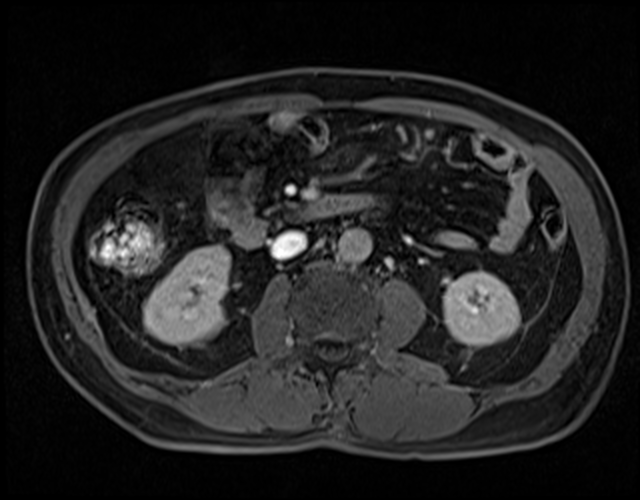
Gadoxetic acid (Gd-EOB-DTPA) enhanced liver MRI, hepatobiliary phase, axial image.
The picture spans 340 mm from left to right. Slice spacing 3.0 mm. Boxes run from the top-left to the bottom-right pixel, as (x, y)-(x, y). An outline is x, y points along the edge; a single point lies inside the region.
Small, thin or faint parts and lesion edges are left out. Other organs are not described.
Right back muscle group (paraspinal): outline (272, 374) (284, 378) (295, 376) (315, 384) (321, 396) (321, 413) (311, 416) (313, 425) (307, 431) (276, 433) (266, 427) (255, 433) (238, 433) (200, 419) (186, 403) (186, 396) (194, 390) (230, 382) (243, 386) (254, 376). The left back muscle group (paraspinal) is seen at outline (346, 374) (368, 378) (395, 374) (416, 382) (453, 386) (469, 396) (471, 409) (459, 425) (443, 433) (403, 439) (374, 435) (356, 423) (354, 412) (344, 407) (338, 397) (338, 382).